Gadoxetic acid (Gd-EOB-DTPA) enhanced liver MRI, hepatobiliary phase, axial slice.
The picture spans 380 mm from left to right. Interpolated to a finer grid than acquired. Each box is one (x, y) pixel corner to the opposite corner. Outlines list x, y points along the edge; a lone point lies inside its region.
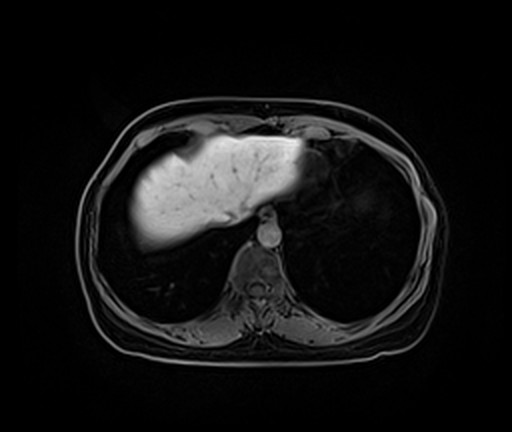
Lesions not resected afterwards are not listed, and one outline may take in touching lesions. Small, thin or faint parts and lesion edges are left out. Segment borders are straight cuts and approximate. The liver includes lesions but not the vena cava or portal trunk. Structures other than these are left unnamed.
The liver lies at (132, 136) to (301, 245).